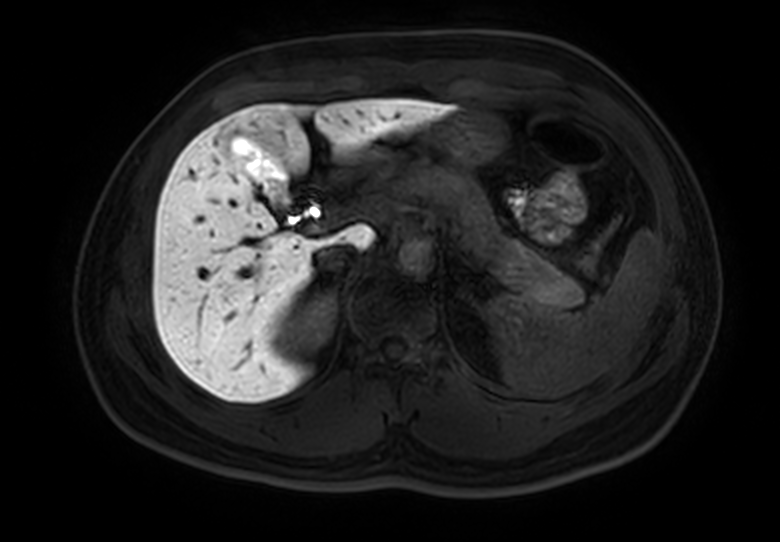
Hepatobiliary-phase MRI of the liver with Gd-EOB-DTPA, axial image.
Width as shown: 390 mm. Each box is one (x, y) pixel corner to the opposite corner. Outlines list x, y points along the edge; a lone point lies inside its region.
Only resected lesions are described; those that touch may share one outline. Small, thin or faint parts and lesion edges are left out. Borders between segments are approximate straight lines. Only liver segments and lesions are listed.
Segment I occupies outline 356,226 367,226 375,234 375,241 373,243 368,243 365,247 338,245 337,247 326,247 325,249 312,251 312,246 318,240 331,238 334,234 346,228 355,228. Segment III: outline 348,100 419,100 453,104 455,111 429,125 378,135 365,155 350,157 330,147 314,117 320,106. Segment IV: outline 266,102 305,106 313,110 313,115 297,118 307,146 307,165 303,171 290,173 276,157 274,148 251,129 232,131 223,144 225,155 200,139 216,122 227,120 248,106. Segment V is seen at outline 194,140 201,140 231,162 243,176 253,205 269,214 274,230 303,236 313,244 309,263 264,271 263,261 252,261 247,275 152,291 154,250 166,188 178,156. Segment VI is seen at outline 302,264 309,264 311,277 275,312 271,343 284,362 309,370 313,381 265,405 238,405 212,397 182,377 158,331 152,292 238,276 257,282 262,272.
This slice passes through no resected lesion.